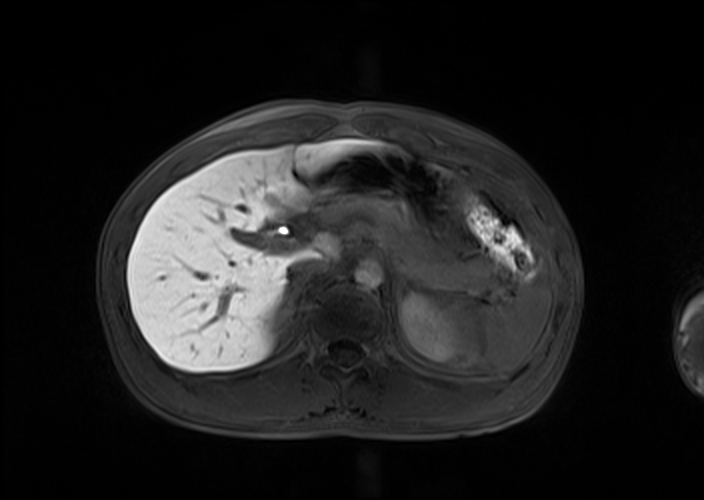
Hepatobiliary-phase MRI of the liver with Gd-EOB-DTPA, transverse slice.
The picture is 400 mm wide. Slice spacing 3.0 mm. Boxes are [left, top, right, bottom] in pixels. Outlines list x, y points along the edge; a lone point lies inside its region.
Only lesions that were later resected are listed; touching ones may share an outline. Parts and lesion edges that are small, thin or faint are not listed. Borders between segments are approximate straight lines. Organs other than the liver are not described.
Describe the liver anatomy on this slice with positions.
Couinaud segment I lies at outline 318,232 335,234 341,240 339,257 328,255 316,247 315,251 319,252 321,257 294,261 292,252 309,246. Couinaud segment III occupies outline 334,138 379,140 385,144 385,147 383,149 366,149 359,153 352,153 347,157 338,159 325,171 313,177 302,177 294,167 296,148 304,142 323,142. Couinaud segment IV is seen at outline 286,144 297,146 293,154 293,177 309,192 309,207 305,213 285,223 260,225 198,171 218,158 242,150 281,148. Couinaud segment VII is seen at outline 280,268 283,268 283,293 271,312 273,351 269,359 227,373 196,373 166,363 144,339 134,319 126,285 126,276. Couinaud segment VIII occupies outline 196,170 263,228 263,239 268,246 291,254 293,261 279,269 126,275 130,240 144,212 168,186.
No resected lesion lies on this slice.